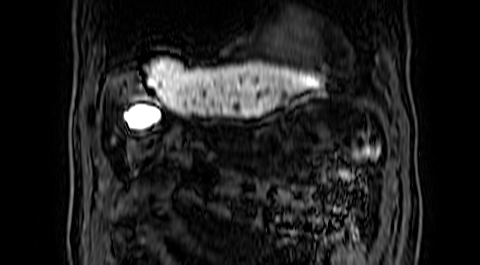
Hepatobiliary-phase MRI of the liver with Gd-EOB-DTPA, coronal reconstruction from the axial series.
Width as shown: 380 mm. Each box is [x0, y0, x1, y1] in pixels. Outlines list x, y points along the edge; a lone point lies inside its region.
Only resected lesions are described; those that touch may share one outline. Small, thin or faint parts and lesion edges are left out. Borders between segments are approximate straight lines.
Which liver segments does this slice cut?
Couinaud segments II, III and IV.
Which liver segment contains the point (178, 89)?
Couinaud segment IV.